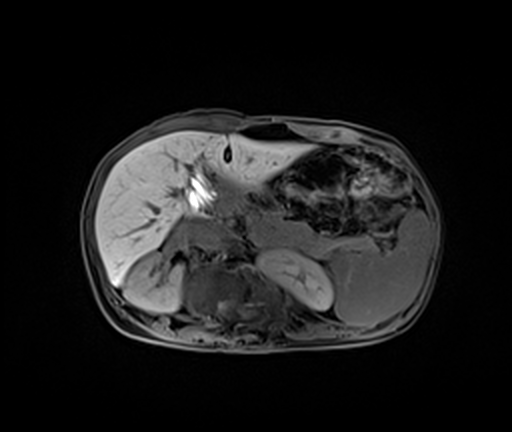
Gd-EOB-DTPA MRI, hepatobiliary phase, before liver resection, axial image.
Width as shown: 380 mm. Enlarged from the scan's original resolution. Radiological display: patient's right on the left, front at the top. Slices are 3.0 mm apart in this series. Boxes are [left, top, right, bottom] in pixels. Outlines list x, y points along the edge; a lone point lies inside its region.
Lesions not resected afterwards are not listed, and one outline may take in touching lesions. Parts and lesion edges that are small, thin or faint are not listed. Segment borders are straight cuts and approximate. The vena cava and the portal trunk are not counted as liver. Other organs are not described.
Liver: outline 176,132 209,132 226,138 243,136 256,142 309,144 311,149 251,187 214,171 201,159 186,163 187,179 175,190 183,204 181,215 169,226 161,243 140,255 127,268 121,281 114,285 108,277 96,239 96,210 104,184 112,168 128,152. The spleen is seen at outline 418,212 427,216 427,257 423,281 415,297 397,315 369,325 348,325 336,313 338,280 332,260 338,254 363,254 372,258 387,254 400,241 404,218.
No lesion that was later resected is cut by this slice.